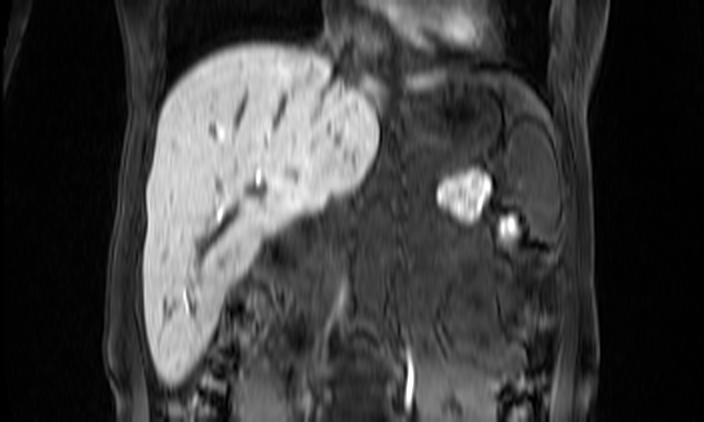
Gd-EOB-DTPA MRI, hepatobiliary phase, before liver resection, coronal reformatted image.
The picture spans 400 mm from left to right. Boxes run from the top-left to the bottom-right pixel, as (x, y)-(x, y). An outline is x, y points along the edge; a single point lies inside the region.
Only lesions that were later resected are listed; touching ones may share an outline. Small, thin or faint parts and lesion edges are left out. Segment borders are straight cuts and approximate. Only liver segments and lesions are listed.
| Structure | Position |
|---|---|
| Couinaud segment I | outline (335, 79) (348, 79) (355, 85) (355, 93) (369, 101) (379, 135) (369, 172) (349, 199) (313, 205) (310, 199) (302, 199) (292, 180) (324, 119) (322, 106) (329, 105) (330, 96) (342, 88) |
| Couinaud segment II | outline (365, 79) (380, 79) (383, 85) (383, 93) (385, 98) (379, 101) (376, 115) (374, 114) (370, 101) (366, 98) (366, 96) (364, 94) (356, 93) (358, 85) (363, 84) and outline (409, 74) (444, 74) (445, 77) (436, 89) (405, 89) (404, 80) |
| Couinaud segment V | outline (291, 184) (305, 204) (315, 209) (301, 210) (294, 221) (287, 222) (286, 231) (265, 233) (261, 251) (245, 278) (223, 296) (223, 309) (207, 346) (180, 384) (163, 384) (152, 362) (142, 299) (148, 185) |
| Couinaud segment VIII | outline (231, 42) (290, 42) (303, 53) (326, 58) (331, 64) (331, 94) (321, 106) (323, 119) (291, 183) (148, 184) (160, 112) (172, 85) (178, 83) (184, 69) (192, 69) (207, 53) (229, 47) |
| focal liver lesion | outline (190, 280) (199, 280) (199, 283) (197, 286) (199, 291) (199, 304) (198, 305) (189, 305) (188, 304) (188, 296) (194, 294) (194, 291) (192, 289) (188, 288); in Couinaud segment V; measuring 16 mm on this slice |